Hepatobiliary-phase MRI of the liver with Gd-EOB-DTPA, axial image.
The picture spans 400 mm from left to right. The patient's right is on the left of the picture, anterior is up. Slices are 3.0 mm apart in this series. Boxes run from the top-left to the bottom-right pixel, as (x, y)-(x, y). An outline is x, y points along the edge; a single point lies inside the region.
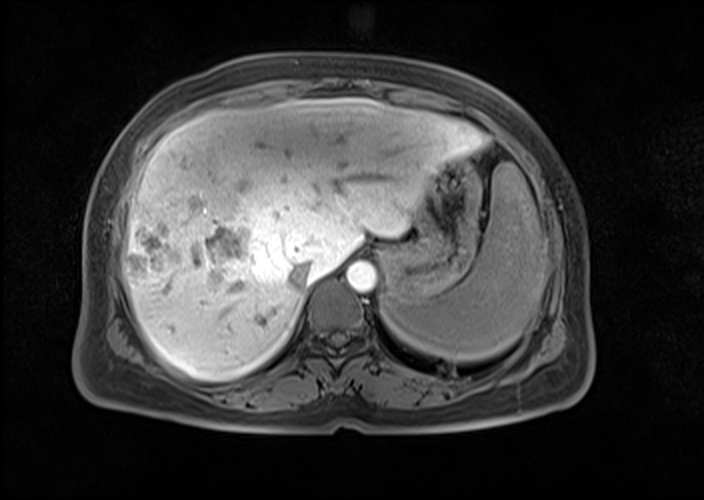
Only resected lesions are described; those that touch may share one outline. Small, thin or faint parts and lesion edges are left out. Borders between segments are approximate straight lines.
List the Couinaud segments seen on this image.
Couinaud segments I, II, IV, VII and VIII.
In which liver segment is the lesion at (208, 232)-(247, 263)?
Couinaud segment VIII.
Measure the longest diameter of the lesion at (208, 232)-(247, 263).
About 23 mm.
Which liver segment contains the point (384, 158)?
Couinaud segment II.